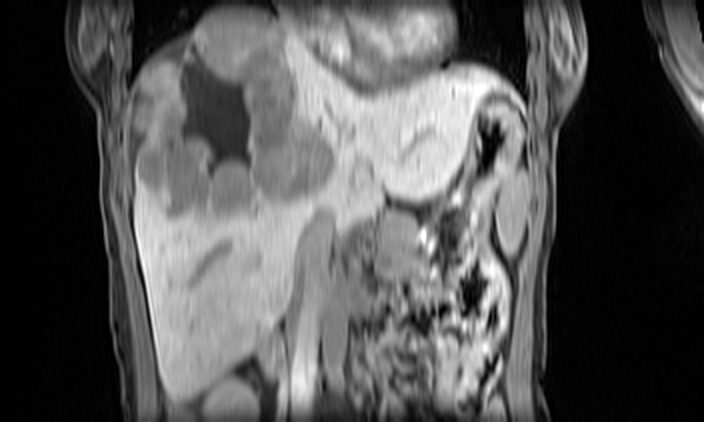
Gd-EOB-DTPA MRI, hepatobiliary phase, before liver resection, coronal reconstruction from the axial series.
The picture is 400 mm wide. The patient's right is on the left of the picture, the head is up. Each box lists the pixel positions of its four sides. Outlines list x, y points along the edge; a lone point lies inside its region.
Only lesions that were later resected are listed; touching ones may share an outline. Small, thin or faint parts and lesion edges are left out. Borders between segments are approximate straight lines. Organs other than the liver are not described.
Segment I: outline (353, 142) (361, 143) (363, 156) (369, 159) (373, 183) (383, 186) (383, 204) (373, 212) (368, 226) (339, 231) (322, 201) (334, 193) (336, 170) (352, 151). Segment II lies at outline (450, 69) (489, 69) (499, 75) (503, 91) (491, 89) (477, 106) (455, 177) (446, 189) (375, 184) (370, 159) (362, 143) (354, 141) (354, 95) (386, 95) (419, 84) (425, 74) (448, 74). Segment III: outline (384, 190) (445, 190) (445, 193) (437, 194) (435, 199) (425, 199) (422, 205) (405, 205) (402, 199) (384, 194). Segment IV occupies outline (342, 84) (343, 88) (350, 90) (353, 95) (353, 141) (351, 151) (347, 152) (344, 157) (342, 157). Segment V occupies outline (158, 232) (299, 232) (293, 254) (289, 304) (259, 333) (242, 358) (223, 368) (194, 395) (187, 395) (186, 405) (170, 404) (158, 362) (158, 307) (154, 304) (158, 299). Segment VI occupies outline (134, 232) (157, 232) (157, 299) (153, 302) (157, 307) (155, 312) (157, 317) (157, 347) (152, 325) (152, 312) (148, 309) (150, 302) (144, 270) (140, 262). Segment VII occupies outline (159, 47) (161, 220) (157, 231) (134, 231) (136, 217) (132, 207) (136, 180) (134, 170) (128, 167) (132, 159) (126, 156) (130, 151) (130, 127) (126, 122) (132, 109) (134, 80). Segment VIII occupies outline (215, 5) (256, 5) (275, 21) (294, 21) (323, 72) (338, 74) (341, 80) (341, 167) (335, 170) (333, 193) (321, 201) (302, 231) (158, 231) (162, 220) (162, 48) (175, 37) (188, 37) (194, 22). The focal liver lesion occupies outline (215, 5) (252, 5) (299, 38) (291, 48) (301, 54) (291, 59) (299, 69) (299, 114) (316, 121) (337, 149) (337, 172) (300, 205) (178, 221) (143, 215) (142, 180) (126, 156) (138, 75) (159, 47) (188, 37), located in segment VIII, extending into segment VII, longest diameter 135 mm here, hypointense to the surrounding liver.